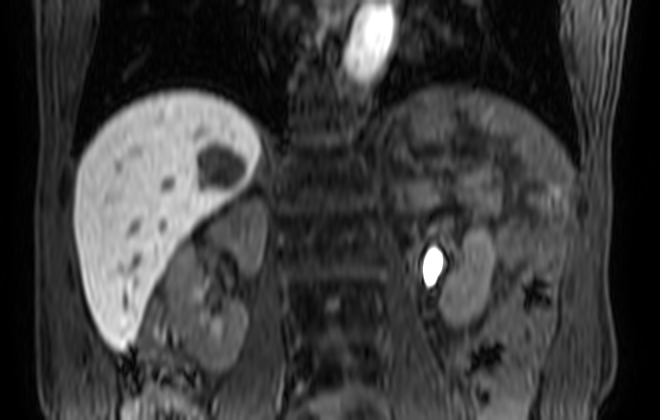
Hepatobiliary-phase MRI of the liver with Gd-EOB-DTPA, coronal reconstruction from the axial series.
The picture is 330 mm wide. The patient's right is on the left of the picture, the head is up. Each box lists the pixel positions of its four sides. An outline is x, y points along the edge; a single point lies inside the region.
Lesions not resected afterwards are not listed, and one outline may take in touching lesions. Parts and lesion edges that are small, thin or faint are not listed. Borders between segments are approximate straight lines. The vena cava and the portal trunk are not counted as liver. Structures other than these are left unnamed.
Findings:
- Liver: left=74, top=92, right=259, bottom=350
- Spleen: outline (497, 104) (514, 104) (522, 108) (531, 122) (541, 129) (543, 138) (553, 141) (553, 158) (548, 163) (542, 167) (527, 163) (514, 129) (497, 127) (484, 118) (484, 109)
- Focal liver lesion: left=196, top=140, right=247, bottom=191; lying in S7, partly also S6; 29 mm across on this slice; hypointense relative to the liver